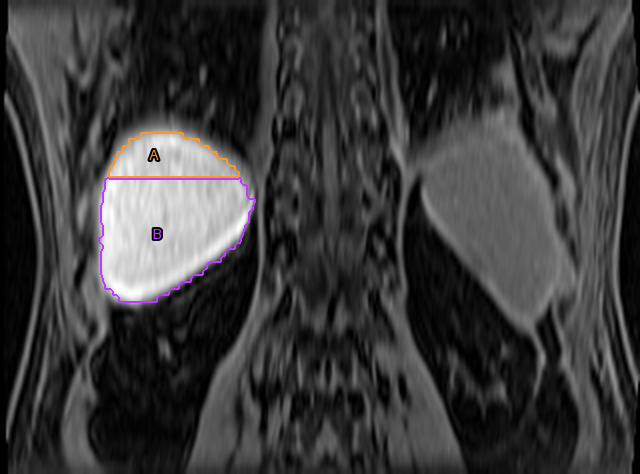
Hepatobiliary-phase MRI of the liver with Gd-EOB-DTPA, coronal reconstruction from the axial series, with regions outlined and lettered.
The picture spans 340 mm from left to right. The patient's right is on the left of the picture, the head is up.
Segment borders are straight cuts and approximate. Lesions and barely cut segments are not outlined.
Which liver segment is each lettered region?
A: segment VII
B: segment VI